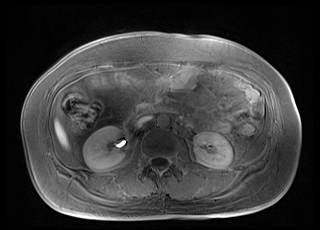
Preoperative liver MRI, hepatobiliary phase (gadoxetate), axial image.
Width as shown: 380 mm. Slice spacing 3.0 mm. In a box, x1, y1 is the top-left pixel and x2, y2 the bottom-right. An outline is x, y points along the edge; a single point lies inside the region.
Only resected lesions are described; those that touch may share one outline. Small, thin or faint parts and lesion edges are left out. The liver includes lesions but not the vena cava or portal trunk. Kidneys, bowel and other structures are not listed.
Liver: outline 56,122 57,122 59,124 59,125 60,126 60,127 61,128 63,133 64,134 64,136 65,137 66,142 67,143 66,145 64,145 61,142 61,141 60,140 58,135 57,134 56,128 55,127 55,123. The right paraspinal musculature lies at x1=85 y1=171 x2=155 y2=198. The left paraspinal musculature lies at x1=165 y1=173 x2=233 y2=199.